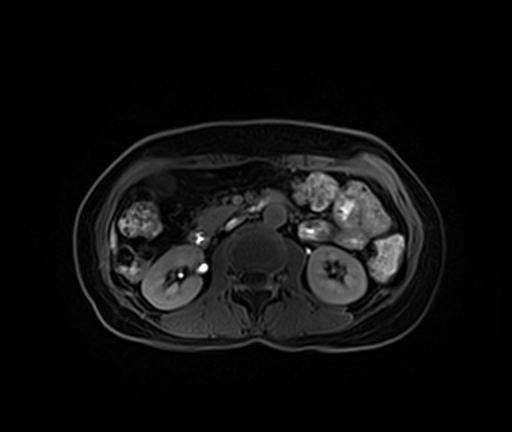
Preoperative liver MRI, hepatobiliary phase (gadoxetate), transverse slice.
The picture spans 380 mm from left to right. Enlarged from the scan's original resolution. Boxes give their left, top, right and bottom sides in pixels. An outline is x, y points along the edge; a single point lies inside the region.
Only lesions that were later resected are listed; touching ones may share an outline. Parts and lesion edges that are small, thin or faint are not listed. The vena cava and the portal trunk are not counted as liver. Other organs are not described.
{"right paraspinal muscle group": "outline (220, 296) (229, 296) (230, 302) (241, 304) (249, 314) (247, 327) (237, 335) (176, 335) (162, 327) (164, 314) (193, 308)", "left paraspinal muscle group": "outline (290, 296) (299, 296) (314, 308) (349, 312) (353, 316) (353, 323) (349, 327) (327, 333) (306, 331) (276, 335) (264, 325) (264, 312) (270, 304) (287, 300)"}